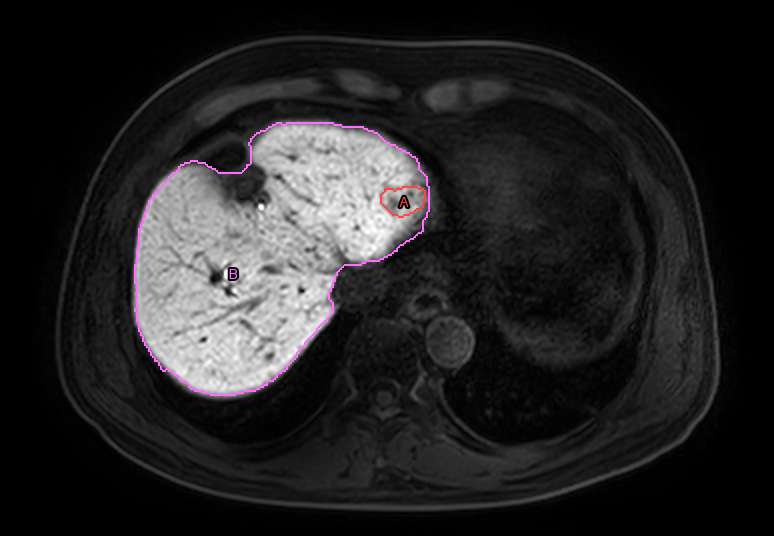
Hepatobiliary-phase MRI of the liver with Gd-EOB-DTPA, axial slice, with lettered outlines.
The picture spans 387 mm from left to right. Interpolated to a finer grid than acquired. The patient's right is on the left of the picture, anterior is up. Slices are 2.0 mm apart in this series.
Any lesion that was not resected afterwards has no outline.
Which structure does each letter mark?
A: lesion (later resected)
B: liver